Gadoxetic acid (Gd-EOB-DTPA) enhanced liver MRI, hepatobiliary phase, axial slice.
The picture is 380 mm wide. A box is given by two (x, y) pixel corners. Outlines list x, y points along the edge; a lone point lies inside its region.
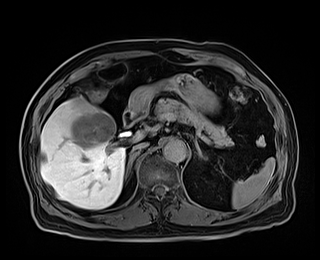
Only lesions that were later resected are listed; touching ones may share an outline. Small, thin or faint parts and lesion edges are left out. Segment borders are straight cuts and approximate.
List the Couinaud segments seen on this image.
Segments V and VI.
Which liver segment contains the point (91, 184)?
Segment VI.
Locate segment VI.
(40, 157)-(124, 210).
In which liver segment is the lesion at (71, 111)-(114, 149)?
Segment V.
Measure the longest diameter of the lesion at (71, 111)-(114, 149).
About 54 mm.
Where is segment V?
(40, 96)-(124, 158).
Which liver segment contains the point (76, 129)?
Segment V.